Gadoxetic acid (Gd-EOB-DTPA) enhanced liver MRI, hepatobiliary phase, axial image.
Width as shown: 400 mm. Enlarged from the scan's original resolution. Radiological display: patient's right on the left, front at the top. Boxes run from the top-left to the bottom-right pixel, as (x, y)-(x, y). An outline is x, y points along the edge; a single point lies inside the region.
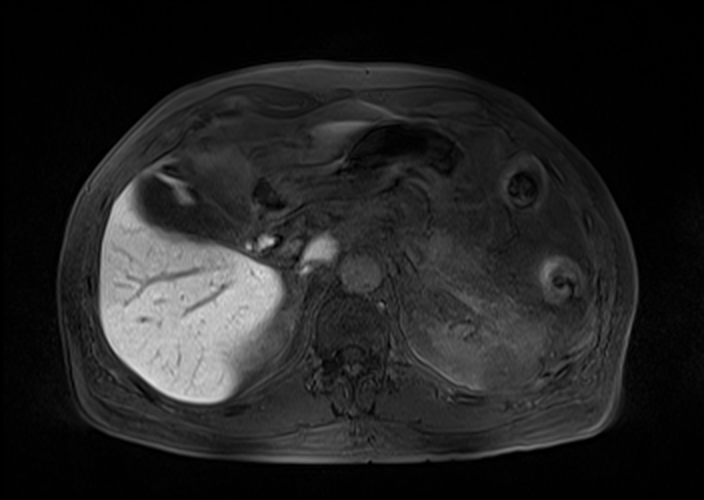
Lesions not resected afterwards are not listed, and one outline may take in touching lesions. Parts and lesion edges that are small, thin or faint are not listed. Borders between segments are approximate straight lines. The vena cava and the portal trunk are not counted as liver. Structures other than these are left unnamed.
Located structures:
- Liver: outline (126, 190) (131, 192) (133, 213) (148, 228) (168, 238) (233, 250) (267, 266) (279, 282) (279, 299) (235, 360) (235, 383) (223, 399) (207, 403) (186, 401) (160, 391) (116, 353) (106, 335) (102, 309) (102, 244) (112, 208) and outline (324, 232) (329, 232) (329, 235) (339, 242) (339, 249) (333, 259) (331, 261) (312, 259) (306, 261) (305, 265) (300, 265) (300, 260) (304, 255) (304, 248) (316, 236)
- Spleen: outline (502, 348) (511, 348) (512, 352) (527, 356) (529, 377) (521, 385) (504, 387) (503, 391) (498, 391) (497, 387) (490, 385) (488, 372) (490, 356) (501, 352)
This slice passes through no resected lesion.